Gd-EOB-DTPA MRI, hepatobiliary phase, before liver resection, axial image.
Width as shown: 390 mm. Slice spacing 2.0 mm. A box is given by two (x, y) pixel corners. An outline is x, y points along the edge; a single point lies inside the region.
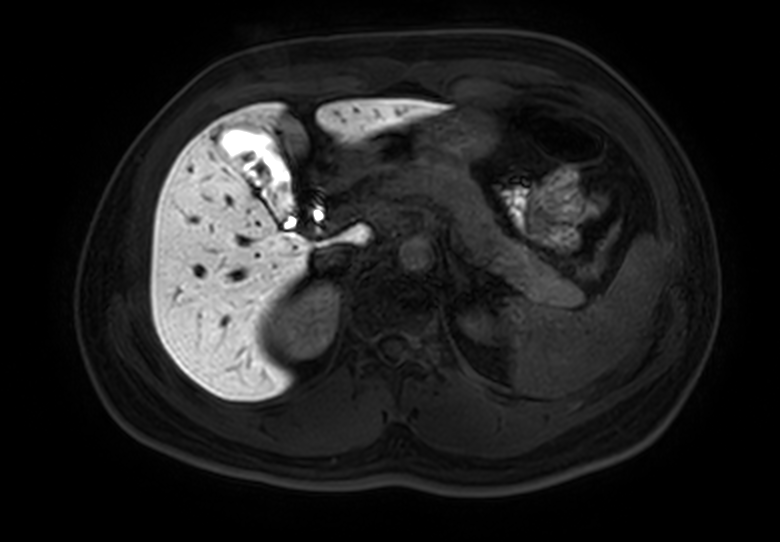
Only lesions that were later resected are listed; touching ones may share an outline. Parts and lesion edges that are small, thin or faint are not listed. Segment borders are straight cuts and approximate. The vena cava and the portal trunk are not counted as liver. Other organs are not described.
The liver occupies box (150, 102)-(309, 399) and box (312, 98)-(453, 141) and outline (356, 224) (361, 224) (362, 226) (367, 226) (369, 228) (369, 237) (366, 237) (361, 243) (354, 243) (353, 241) (348, 241) (347, 243) (332, 243) (331, 245) (316, 245) (314, 247) (314, 242) (316, 240) (331, 240) (332, 238) (339, 238) (342, 235) (342, 232) (345, 232) (346, 230) (351, 230). The spleen is seen at outline (640, 238) (651, 240) (657, 252) (657, 293) (645, 327) (627, 351) (591, 381) (563, 393) (528, 393) (520, 387) (510, 371) (508, 318) (522, 312) (534, 316) (585, 312) (610, 291) (630, 246).
No lesion that was later resected is cut by this slice.